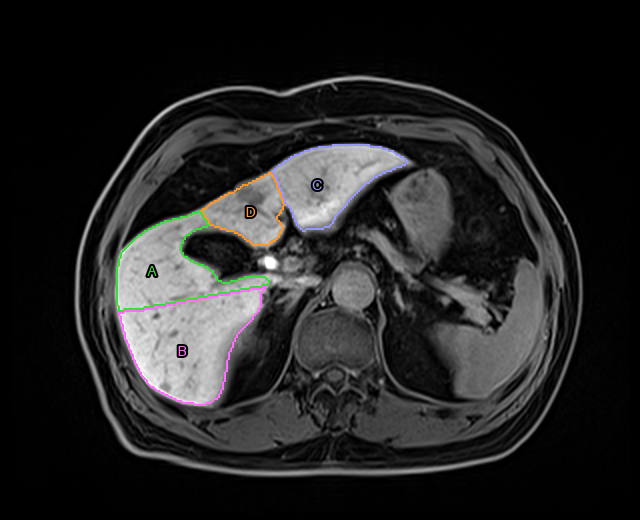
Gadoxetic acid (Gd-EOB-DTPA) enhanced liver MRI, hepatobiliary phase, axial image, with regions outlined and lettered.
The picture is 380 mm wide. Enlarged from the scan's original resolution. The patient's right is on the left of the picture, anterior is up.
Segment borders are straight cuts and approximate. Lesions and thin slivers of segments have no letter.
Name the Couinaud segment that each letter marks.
A: segment V
B: segment VI
C: segment III
D: segment IV